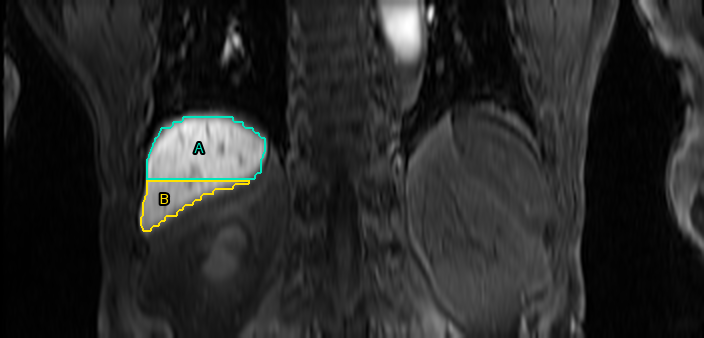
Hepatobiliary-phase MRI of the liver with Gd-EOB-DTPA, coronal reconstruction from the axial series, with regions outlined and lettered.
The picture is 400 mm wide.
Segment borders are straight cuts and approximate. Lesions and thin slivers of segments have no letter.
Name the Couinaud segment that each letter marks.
A: segment VII
B: segment VI